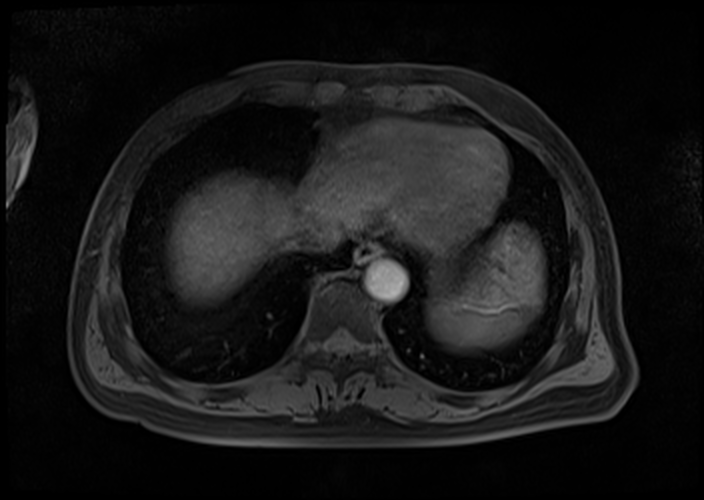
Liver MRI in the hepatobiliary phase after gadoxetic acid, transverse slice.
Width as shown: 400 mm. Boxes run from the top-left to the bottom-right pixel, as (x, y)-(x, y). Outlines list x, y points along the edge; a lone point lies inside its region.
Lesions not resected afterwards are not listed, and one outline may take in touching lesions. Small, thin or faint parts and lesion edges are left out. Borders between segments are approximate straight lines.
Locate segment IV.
Outline (218, 194) (245, 194) (259, 198) (260, 204) (268, 196) (281, 194) (291, 198) (297, 211) (295, 217) (288, 217).
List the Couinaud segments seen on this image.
Segments IV, VII and VIII.
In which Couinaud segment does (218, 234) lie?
Segment VIII.